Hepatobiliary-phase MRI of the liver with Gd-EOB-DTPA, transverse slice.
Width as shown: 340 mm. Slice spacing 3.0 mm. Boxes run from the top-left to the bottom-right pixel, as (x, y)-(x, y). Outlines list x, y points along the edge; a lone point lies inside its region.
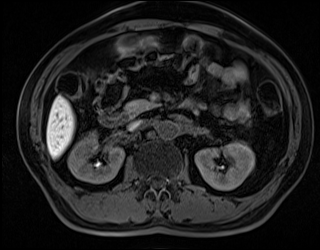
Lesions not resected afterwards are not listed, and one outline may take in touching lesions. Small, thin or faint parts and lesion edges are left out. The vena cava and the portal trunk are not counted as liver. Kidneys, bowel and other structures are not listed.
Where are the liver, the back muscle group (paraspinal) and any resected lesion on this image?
Liver: outline (58, 94) (60, 94) (70, 105) (75, 115) (76, 124) (72, 140) (64, 153) (56, 161) (51, 157) (47, 148) (46, 135) (50, 110). The right back muscle group (paraspinal) occupies outline (128, 189) (138, 190) (135, 197) (138, 202) (141, 202) (145, 196) (155, 201) (154, 209) (145, 211) (148, 216) (143, 222) (135, 222) (130, 217) (126, 222) (102, 221) (86, 215) (78, 207) (77, 202) (83, 196) (109, 195). The left back muscle group (paraspinal) is seen at outline (186, 189) (200, 192) (205, 197) (226, 199) (237, 210) (232, 216) (212, 221) (196, 222) (189, 217) (176, 221) (172, 217) (172, 209) (166, 209) (163, 202) (169, 197) (177, 203) (180, 192).